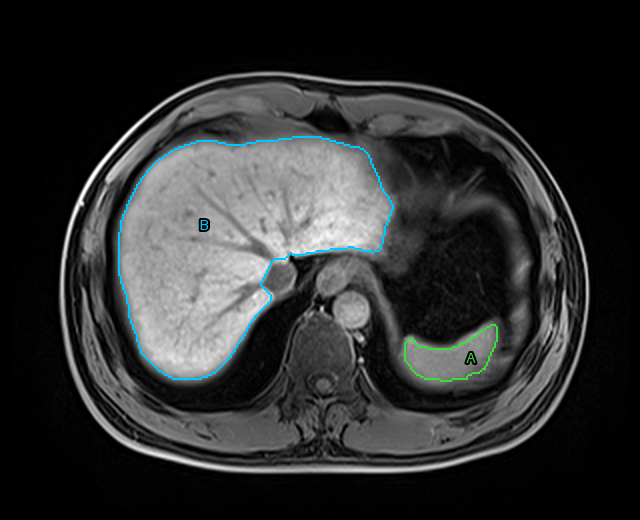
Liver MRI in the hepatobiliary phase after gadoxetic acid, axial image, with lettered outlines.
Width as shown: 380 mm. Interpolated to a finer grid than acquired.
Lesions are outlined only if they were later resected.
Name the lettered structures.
A: spleen
B: liver